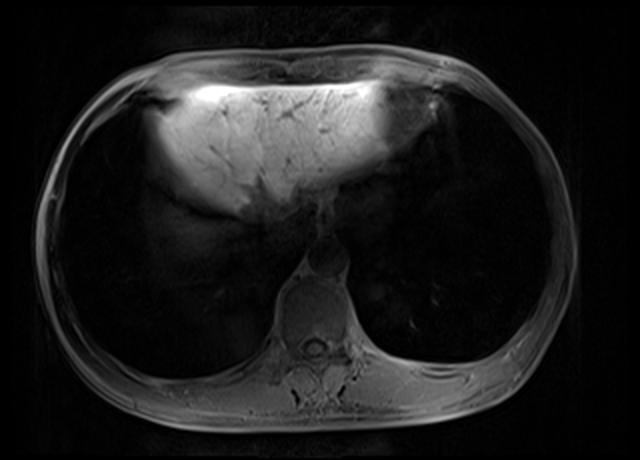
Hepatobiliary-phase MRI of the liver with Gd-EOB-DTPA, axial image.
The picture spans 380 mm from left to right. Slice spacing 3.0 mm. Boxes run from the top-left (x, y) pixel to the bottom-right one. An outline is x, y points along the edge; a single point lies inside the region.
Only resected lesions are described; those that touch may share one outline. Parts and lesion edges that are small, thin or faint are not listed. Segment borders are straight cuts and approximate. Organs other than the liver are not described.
{"segment 2": "(307, 133)", "segment 4": "(219, 124)", "segment 8": "(195, 178)"}
No resected lesion lies on this slice.